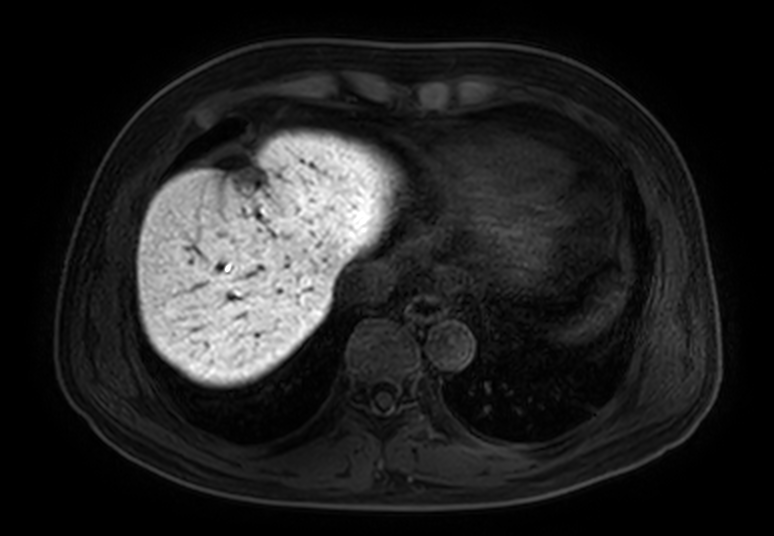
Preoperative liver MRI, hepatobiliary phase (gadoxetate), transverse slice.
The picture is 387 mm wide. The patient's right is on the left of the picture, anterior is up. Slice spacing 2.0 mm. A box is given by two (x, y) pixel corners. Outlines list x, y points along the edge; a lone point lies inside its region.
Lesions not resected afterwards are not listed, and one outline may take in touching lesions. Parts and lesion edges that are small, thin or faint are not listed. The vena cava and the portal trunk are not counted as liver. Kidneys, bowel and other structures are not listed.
{"liver": "(138, 130)-(415, 383)"}
No lesion that was later resected is cut by this slice.